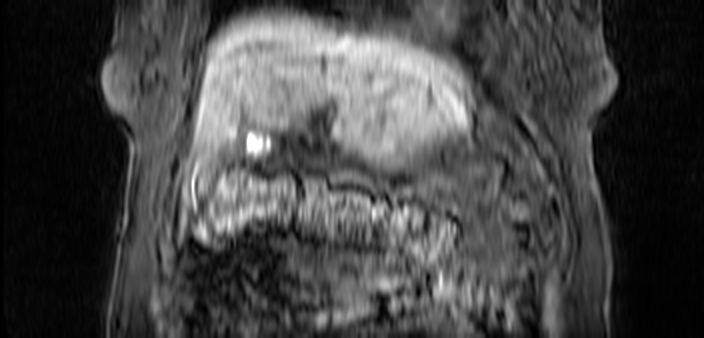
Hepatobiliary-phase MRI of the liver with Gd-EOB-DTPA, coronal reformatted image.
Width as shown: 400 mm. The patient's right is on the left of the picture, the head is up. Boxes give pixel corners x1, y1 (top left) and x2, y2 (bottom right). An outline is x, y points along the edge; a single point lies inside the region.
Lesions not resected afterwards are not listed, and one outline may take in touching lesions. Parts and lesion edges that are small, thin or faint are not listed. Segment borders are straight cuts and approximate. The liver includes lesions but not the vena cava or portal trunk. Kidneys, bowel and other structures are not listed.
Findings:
- Liver: x1=192 y1=16 x2=471 y2=184
No lesion that was later resected is cut by this slice.